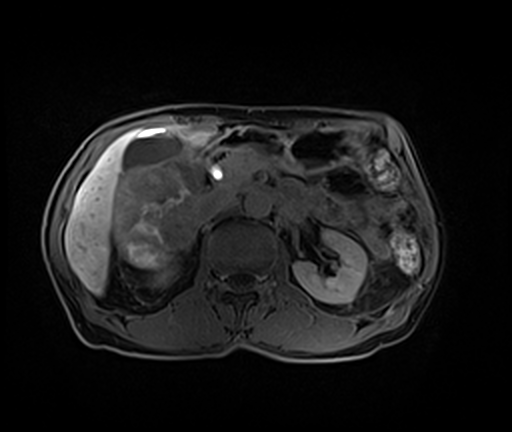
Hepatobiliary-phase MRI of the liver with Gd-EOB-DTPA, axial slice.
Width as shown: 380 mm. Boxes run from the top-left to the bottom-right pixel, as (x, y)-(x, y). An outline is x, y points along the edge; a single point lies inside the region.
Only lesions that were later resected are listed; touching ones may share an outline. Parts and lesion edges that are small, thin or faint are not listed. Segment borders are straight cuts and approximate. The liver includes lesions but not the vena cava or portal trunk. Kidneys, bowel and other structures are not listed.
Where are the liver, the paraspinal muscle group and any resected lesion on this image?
The liver is seen at (66, 128)-(209, 293). The right paraspinal muscle group is seen at (130, 302)-(233, 347). The left paraspinal muscle group lies at (246, 296)-(355, 349). The focal liver lesion is seen at (116, 162)-(199, 269), lying in segment 6 with extension into segment 5, measuring 85 mm on this slice, hypointense relative to the liver.